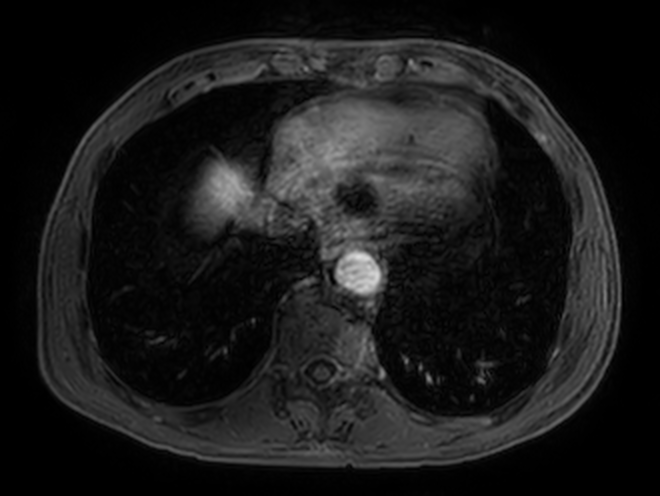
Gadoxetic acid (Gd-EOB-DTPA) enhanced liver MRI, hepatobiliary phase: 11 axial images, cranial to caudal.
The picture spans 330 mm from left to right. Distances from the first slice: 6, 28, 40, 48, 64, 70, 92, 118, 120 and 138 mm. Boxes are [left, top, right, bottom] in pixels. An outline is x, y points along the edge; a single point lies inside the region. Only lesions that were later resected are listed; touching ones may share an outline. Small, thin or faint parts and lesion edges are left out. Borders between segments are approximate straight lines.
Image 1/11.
Shows segments IV and VIII.
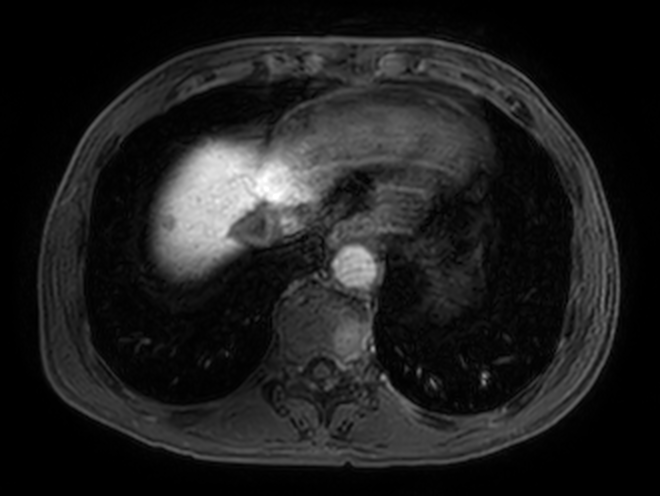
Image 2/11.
Shows segments II, IV, VII and VIII. Hepatic lesion 3 at [164, 216, 177, 229], located in segment VIII, 7 mm across on this slice, darker than the surrounding parenchyma.
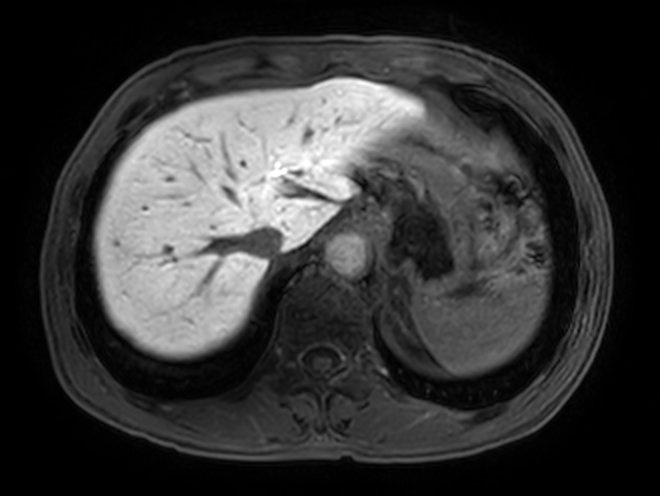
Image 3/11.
Shows segments I, II, IV, VII and VIII.
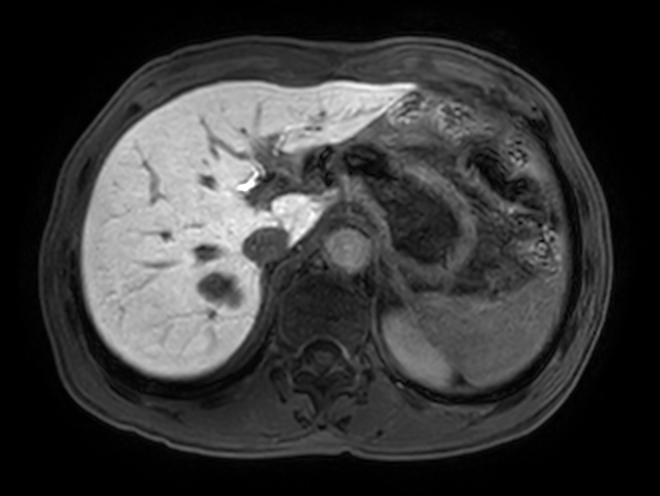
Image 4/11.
Shows segments I, III, IV, VII and VIII. Hepatic lesion 1 at [196, 272, 243, 309], lying in segment VII, measuring 26 mm on this slice, hypointense relative to the liver.
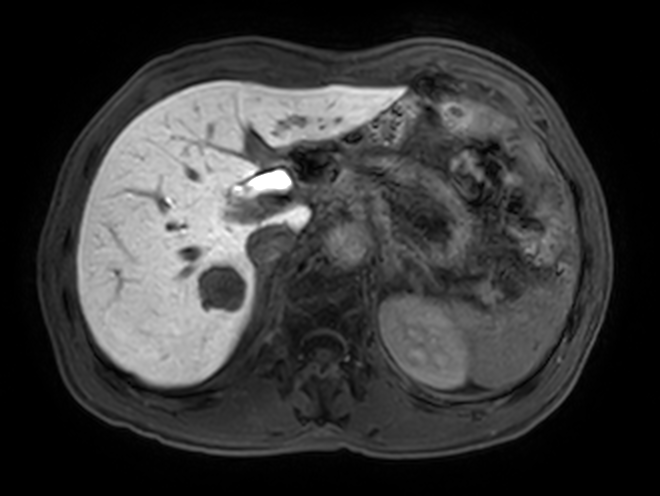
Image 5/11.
Shows segments I, III, IV, VII and VIII. Hepatic lesion 1 at [198, 264, 247, 311], in segment VII, longest diameter 28 mm here, darker than the surrounding parenchyma.
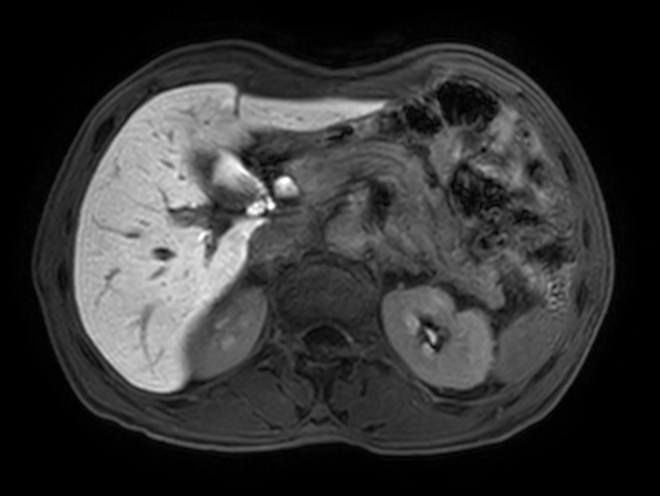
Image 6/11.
Shows segments III, IV, V and VI.
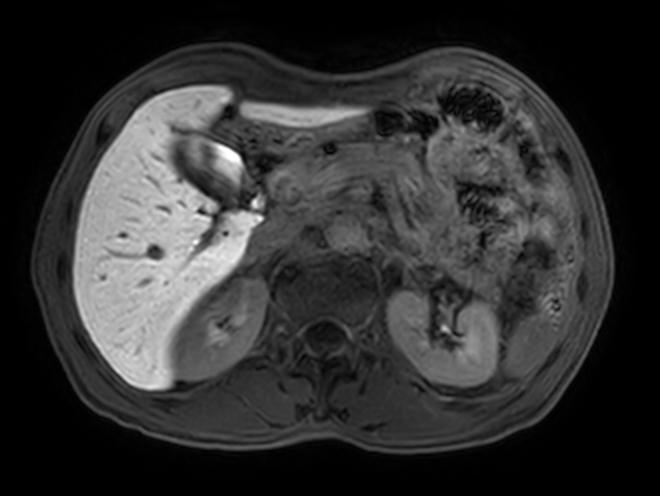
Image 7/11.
Shows segments III, IV, V and VI.
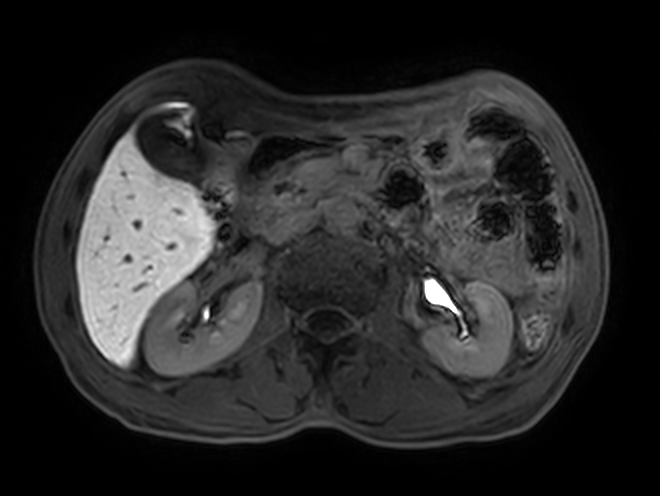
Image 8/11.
Shows segments V and VI.
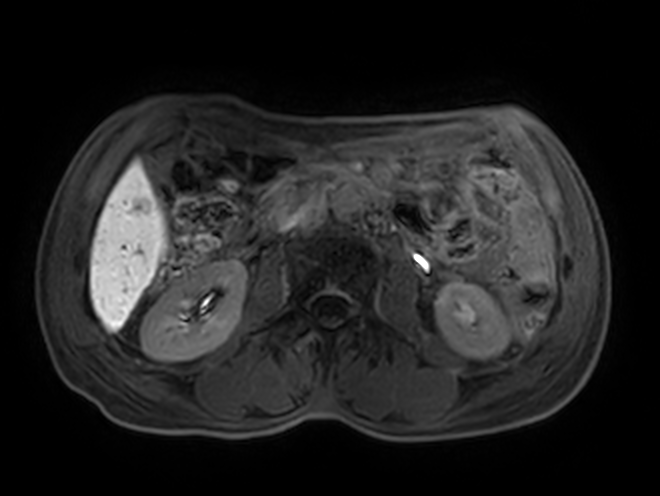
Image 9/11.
Shows the liver. Hepatic lesion 2 at [132, 198, 151, 213], 11 mm across on this slice, hypointense to the surrounding liver.
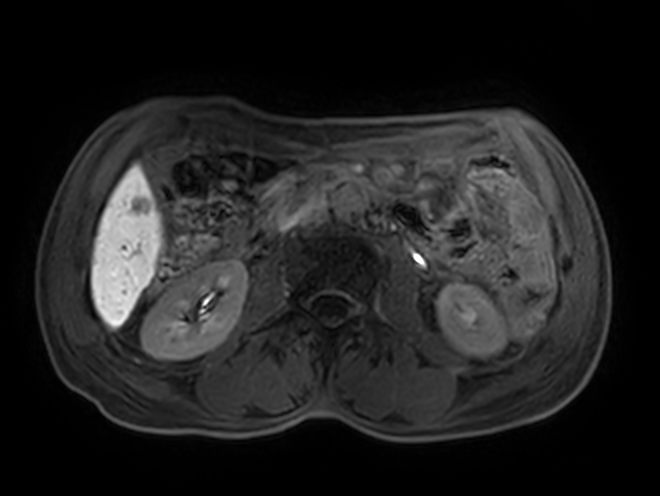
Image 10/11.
Shows the liver. Hepatic lesion 2 at [132, 196, 151, 213], longest diameter 11 mm here, darker than the surrounding parenchyma.
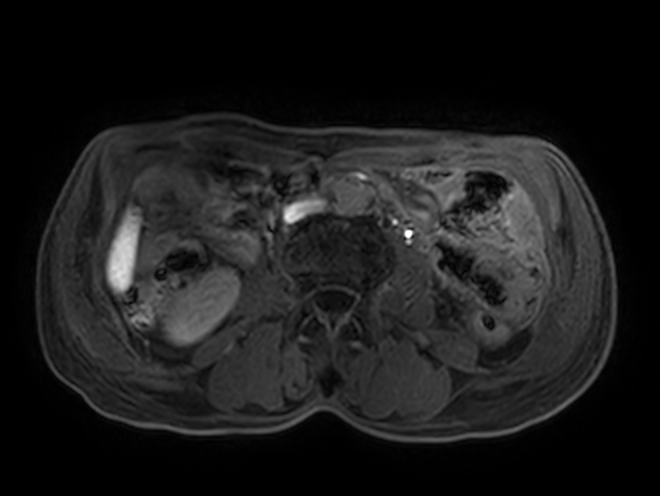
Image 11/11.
Shows the liver.
Overall: hepatic lesion 1 in segment VII, up to 28 mm across; hepatic lesion 2, up to 11 mm across; hepatic lesion 3 in segment VIII, up to 7 mm across; later resected.